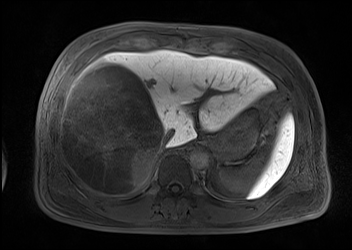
Preoperative liver MRI, hepatobiliary phase (gadoxetate), axial slice.
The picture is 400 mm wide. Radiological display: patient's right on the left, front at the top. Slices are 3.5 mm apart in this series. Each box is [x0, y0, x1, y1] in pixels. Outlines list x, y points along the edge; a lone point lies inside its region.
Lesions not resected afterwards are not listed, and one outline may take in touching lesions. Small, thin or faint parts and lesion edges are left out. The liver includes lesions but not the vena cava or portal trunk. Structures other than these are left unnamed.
The liver occupies box [60, 50, 276, 196] and outline 291,112 294,121 294,139 289,164 284,173 264,194 257,198 245,198 268,161 279,122 286,113. The spleen occupies outline 256,158 259,158 262,161 262,165 250,183 249,188 242,194 232,194 220,184 216,177 216,172 219,169 246,169. The lesion is seen at [60, 63, 165, 196], longest diameter 154 mm here, darker than the surrounding parenchyma.